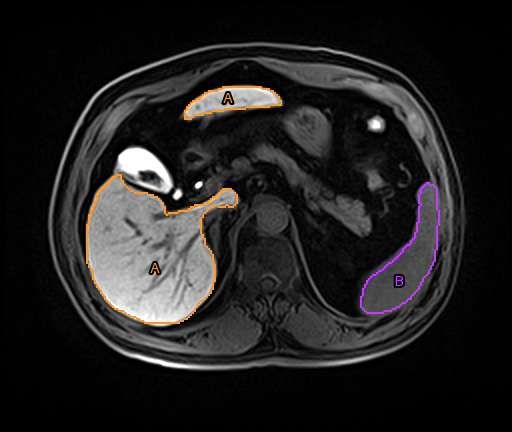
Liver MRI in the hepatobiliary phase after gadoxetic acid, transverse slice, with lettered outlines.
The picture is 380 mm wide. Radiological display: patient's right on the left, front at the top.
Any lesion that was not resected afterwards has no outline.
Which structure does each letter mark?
A: liver
B: spleen